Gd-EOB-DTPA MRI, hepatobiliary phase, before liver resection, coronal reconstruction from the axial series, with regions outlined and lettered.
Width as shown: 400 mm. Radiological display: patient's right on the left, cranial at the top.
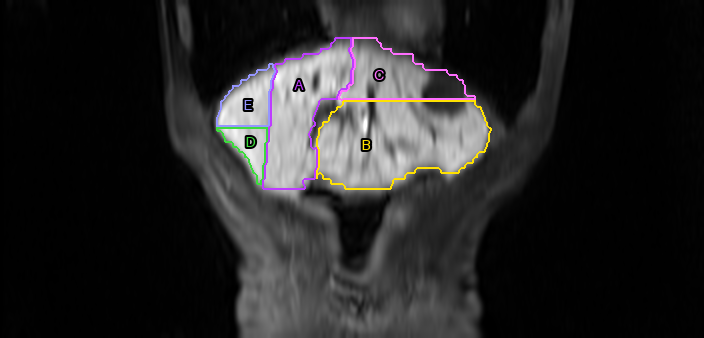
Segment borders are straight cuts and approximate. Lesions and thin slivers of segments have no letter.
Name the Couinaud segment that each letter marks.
A: Couinaud segment IV
B: Couinaud segment III
C: Couinaud segment II
D: Couinaud segment V
E: Couinaud segment VIII